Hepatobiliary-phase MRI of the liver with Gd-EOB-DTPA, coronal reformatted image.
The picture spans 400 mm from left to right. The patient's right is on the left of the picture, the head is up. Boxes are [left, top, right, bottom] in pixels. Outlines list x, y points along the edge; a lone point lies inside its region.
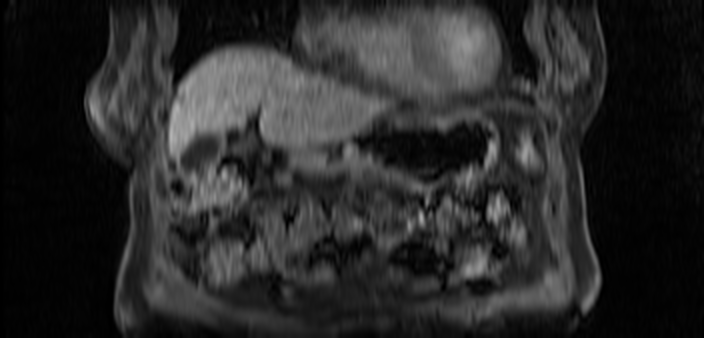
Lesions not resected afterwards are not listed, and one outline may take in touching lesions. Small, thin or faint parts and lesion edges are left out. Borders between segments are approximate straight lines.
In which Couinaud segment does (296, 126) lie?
Segment III.
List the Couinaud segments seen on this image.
Segments II, III and IV.
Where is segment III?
Outline 287,111 379,111 379,114 368,126 353,126 344,142 274,142 272,147 267,147 260,121 275,121.